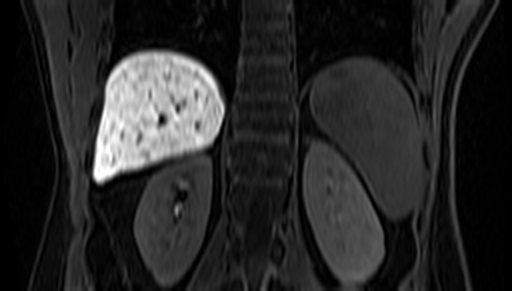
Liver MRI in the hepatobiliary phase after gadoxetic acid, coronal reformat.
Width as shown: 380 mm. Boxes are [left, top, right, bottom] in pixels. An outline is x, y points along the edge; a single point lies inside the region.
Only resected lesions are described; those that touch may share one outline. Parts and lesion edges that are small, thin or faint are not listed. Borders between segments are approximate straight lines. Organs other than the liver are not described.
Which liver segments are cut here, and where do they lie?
S6 is seen at outline 105,105 225,107 213,140 202,149 180,153 178,157 162,157 140,169 124,169 122,173 97,181 94,176 96,146. S7 is seen at outline 134,53 177,53 179,57 195,61 213,82 219,104 106,104 106,86 116,65 120,65 126,57 132,57.
No resected lesion lies on this slice.